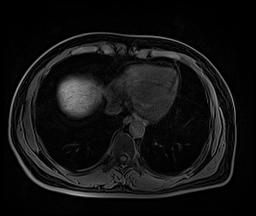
Gadoxetic acid (Gd-EOB-DTPA) enhanced liver MRI, hepatobiliary phase, axial slice.
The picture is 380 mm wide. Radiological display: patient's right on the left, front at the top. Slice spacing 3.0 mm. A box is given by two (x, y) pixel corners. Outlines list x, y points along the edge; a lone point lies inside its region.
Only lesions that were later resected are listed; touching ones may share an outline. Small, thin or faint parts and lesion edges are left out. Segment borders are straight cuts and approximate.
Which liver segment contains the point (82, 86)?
Segment IV (left medial section).
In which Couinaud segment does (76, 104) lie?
Segment VIII (right anterior section, superior).
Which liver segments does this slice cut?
Segments IV and VIII.
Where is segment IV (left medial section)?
Outline (72, 78) (82, 78) (90, 81) (98, 90) (98, 98) (96, 100) (91, 99) (61, 85) (62, 83).
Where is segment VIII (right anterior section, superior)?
Outline (60, 86) (95, 101) (91, 109) (86, 113) (78, 115) (72, 114) (65, 110) (62, 107) (59, 99).